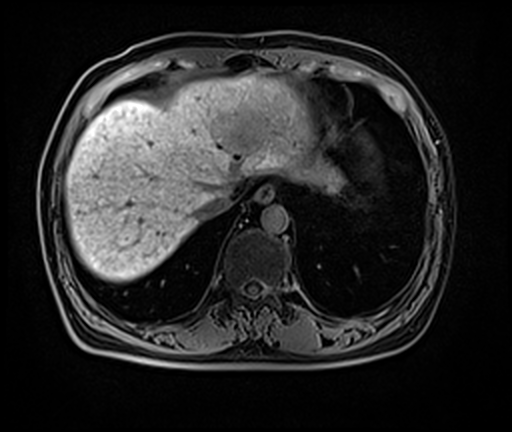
Preoperative liver MRI, hepatobiliary phase (gadoxetate), transverse slice.
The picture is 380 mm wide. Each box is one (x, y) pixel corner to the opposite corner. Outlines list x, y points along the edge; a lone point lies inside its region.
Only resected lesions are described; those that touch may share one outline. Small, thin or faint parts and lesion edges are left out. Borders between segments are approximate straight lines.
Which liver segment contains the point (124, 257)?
Segment VII.
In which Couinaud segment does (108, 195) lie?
Segment VIII.
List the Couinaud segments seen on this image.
Segments II, IV, VII and VIII.
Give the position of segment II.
Outline 248,74 283,80 303,100 313,128 313,153 341,176 341,185 335,191 328,191 317,183 292,179 279,171 240,175 228,181 228,172 214,137 208,82.
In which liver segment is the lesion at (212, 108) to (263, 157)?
Segment II.
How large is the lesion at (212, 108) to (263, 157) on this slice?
About 40 mm.
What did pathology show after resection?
Hepatocellular carcinoma.